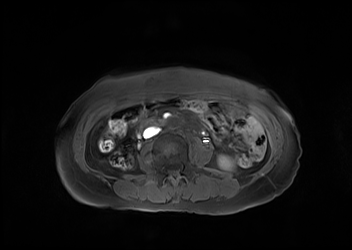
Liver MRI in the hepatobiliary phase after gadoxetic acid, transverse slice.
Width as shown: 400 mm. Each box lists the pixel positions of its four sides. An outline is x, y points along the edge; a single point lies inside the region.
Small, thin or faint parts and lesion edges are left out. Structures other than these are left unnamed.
Right paraspinal muscle group (erector spinae): left=113, top=180, right=171, bottom=202. The left paraspinal muscle group (erector spinae) lies at left=179, top=176, right=237, bottom=201.